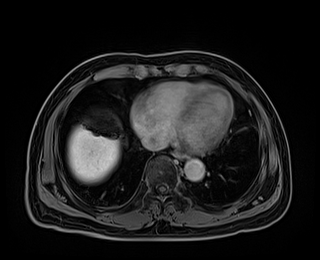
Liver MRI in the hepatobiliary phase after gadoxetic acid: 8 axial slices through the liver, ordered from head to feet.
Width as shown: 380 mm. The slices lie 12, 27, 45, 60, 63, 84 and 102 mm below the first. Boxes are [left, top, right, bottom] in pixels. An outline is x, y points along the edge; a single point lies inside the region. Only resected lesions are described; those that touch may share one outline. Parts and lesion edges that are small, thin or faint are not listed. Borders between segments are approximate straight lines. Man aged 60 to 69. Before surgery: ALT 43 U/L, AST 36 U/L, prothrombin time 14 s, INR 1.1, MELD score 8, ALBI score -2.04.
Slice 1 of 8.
Seen here: segments VII and VIII.
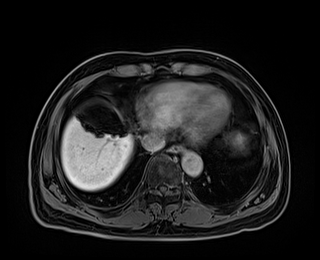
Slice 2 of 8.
Seen here: segments II, VII and VIII.
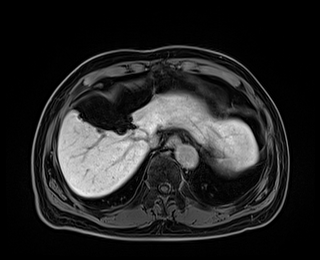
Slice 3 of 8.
Seen here: segments II, IV, VII and VIII.
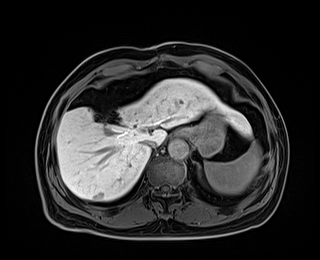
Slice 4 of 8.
Seen here: segments I, II, IV, VII and VIII.
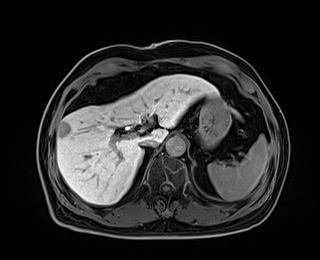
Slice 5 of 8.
Seen here: segments I, II, IV, V and VI. Lesion at [59, 121, 71, 139] and [69, 136, 74, 140], lying in segment V, measuring 23 mm on this slice (largest piece), hypointense relative to the liver.
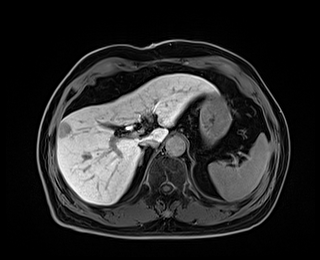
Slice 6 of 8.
Seen here: segments I, III, IV, V and VI. Lesion at [58, 120, 74, 139], lying in segment V, longest diameter 26 mm here, hypointense relative to the liver.
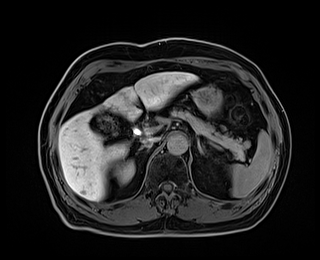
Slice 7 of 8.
Seen here: segments III, IV, V and VI.
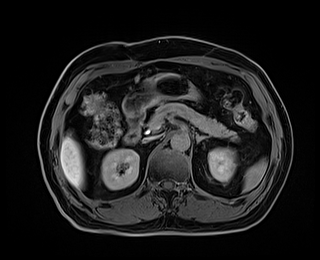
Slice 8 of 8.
Seen here: the liver.
Overall: lesion in segment V with extension into segment VIII, up to 26 mm across; later resected. Pathology after resection: hepatocellular carcinoma. Non-tumoral liver on pathology: fibrosis or cirrhosis.
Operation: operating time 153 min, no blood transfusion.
No post-hepatectomy liver failure of grade B or C was recorded.